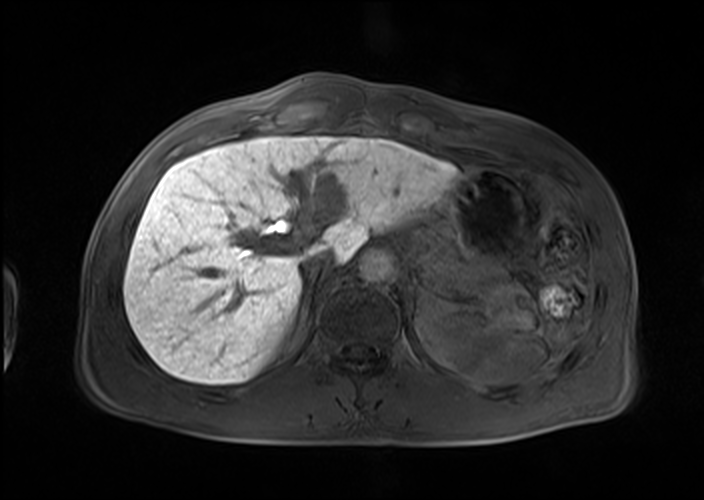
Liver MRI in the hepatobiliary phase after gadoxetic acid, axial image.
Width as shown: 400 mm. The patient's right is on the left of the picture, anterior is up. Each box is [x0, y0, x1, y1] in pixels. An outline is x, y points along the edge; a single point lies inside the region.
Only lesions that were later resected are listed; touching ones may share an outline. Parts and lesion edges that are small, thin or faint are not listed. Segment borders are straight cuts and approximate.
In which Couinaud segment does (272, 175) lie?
Segment IV.
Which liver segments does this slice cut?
Segments I, II, IV, VII and VIII.
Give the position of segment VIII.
Outline 178,158 187,160 203,172 297,248 303,256 299,273 126,267 148,198 160,176.
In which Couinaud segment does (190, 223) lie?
Segment VIII.
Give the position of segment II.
Outline 310,134 393,140 432,158 455,164 459,175 443,199 419,221 399,231 372,233 355,221 336,221 321,235 316,235.
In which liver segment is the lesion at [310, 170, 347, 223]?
Segment II.
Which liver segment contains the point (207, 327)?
Segment VII.
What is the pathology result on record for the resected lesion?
Hepatocellular carcinoma.